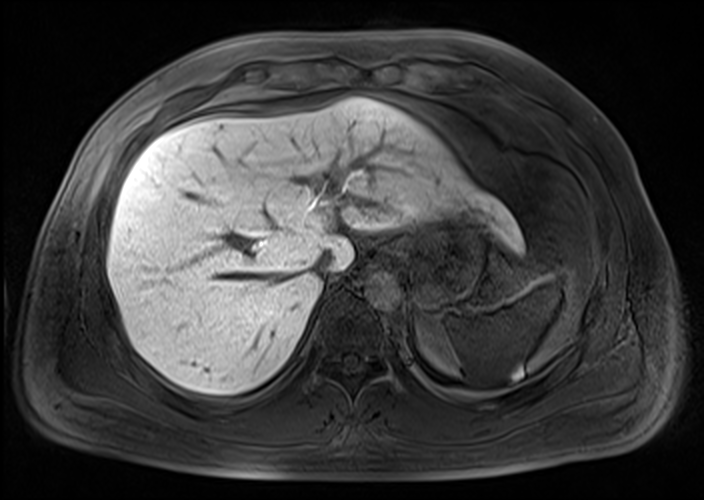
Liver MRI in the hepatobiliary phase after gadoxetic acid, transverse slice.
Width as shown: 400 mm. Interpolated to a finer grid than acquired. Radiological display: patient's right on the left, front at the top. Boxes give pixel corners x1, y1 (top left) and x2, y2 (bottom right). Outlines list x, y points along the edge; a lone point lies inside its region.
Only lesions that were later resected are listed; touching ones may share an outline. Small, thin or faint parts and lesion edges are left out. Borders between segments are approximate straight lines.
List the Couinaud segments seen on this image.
S1, S2, S4, S7 and S8.
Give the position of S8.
Outline 138,158 196,190 245,208 319,244 323,253 311,269 305,271 122,319 108,277 108,236 122,182.
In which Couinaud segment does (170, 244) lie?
S8.
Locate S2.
Outline 348,98 375,98 401,110 425,128 453,156 476,188 493,194 509,210 523,236 525,253 516,253 473,215 450,215 379,231 358,231 343,225 334,229 324,172 304,116.